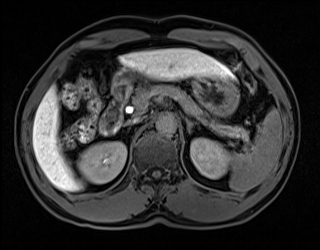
Hepatobiliary-phase MRI of the liver with Gd-EOB-DTPA, transverse slice.
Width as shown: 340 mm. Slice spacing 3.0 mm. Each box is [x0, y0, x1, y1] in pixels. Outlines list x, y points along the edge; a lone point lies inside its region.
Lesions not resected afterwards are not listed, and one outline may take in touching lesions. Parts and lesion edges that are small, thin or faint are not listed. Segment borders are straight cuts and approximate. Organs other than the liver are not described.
{"segment III (left lateral section, inferior)": "(168, 64)", "segment V (right anterior section, inferior)": "(46, 122)", "segment VI (right posterior section, inferior)": "(47, 153)"}
No resected lesion lies on this slice.